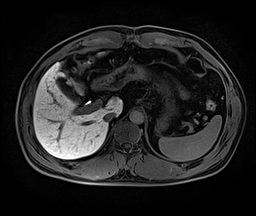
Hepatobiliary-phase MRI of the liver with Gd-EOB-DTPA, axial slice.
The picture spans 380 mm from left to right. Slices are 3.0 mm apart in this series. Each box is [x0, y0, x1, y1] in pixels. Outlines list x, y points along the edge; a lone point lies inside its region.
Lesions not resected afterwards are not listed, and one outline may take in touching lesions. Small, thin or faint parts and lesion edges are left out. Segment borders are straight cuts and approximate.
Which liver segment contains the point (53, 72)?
Couinaud segment IV.
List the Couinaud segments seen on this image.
Couinaud segments I, IV, V and VI.
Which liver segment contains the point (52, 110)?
Couinaud segment V.
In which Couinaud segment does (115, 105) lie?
Couinaud segment I.